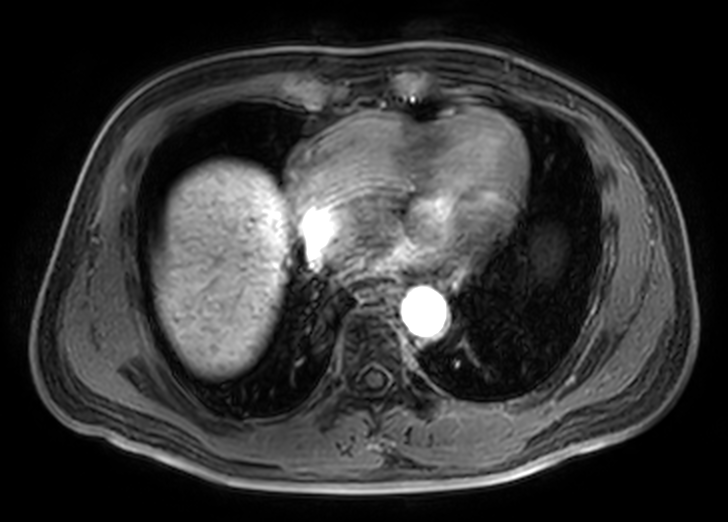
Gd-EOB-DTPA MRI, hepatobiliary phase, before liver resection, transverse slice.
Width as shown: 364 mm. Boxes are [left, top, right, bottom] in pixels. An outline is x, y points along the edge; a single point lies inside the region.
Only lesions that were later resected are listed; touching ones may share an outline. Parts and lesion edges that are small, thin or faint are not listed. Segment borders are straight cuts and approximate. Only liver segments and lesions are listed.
S4 lies at outline 214,164 247,166 267,176 281,200 283,219 212,185 198,173. S7 lies at [156, 256, 283, 375]. S8: outline 194,174 283,220 285,255 156,269 166,239 170,198.
No lesion that was later resected is cut by this slice.